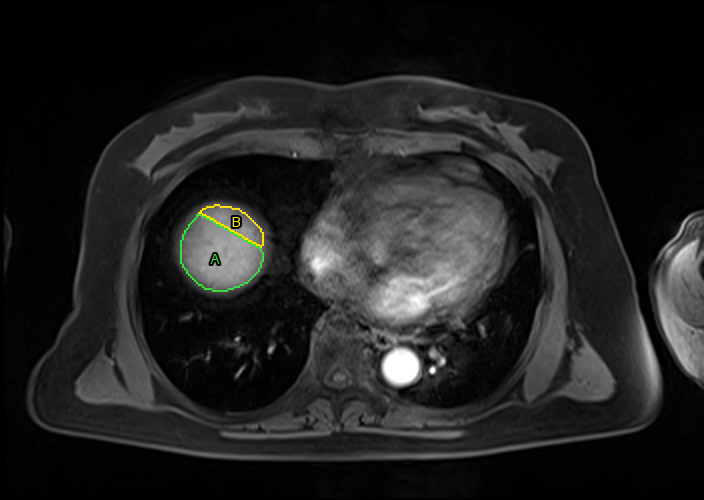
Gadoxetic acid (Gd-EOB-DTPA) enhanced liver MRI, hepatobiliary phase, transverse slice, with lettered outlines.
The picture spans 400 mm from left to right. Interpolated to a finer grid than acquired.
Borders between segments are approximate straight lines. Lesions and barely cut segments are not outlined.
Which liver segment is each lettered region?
A: Couinaud segment VIII
B: Couinaud segment IV